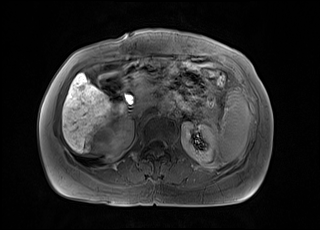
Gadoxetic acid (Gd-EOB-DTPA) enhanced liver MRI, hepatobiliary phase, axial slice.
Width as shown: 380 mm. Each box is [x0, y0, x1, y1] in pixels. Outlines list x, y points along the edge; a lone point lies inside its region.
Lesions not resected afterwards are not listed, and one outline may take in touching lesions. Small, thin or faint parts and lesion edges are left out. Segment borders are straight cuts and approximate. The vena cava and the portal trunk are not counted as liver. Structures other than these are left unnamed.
{"liver": "outline 79,74 83,74 91,85 102,92 107,97 111,105 106,123 107,129 110,134 109,142 96,145 92,139 89,140 84,143 82,151 77,151 69,145 62,130 63,106 70,86", "spleen": "outline 235,89 240,92 248,109 248,133 245,145 241,151 232,158 226,158 220,150 220,140 226,128 232,92", "right paraspinal muscle group (erector spinae)": "outline 128,161 133,163 137,170 142,168 142,164 146,164 150,168 150,172 144,175 143,180 136,182 128,181 126,183 112,183 102,180 95,172 98,169 115,170", "left paraspinal muscle group (erector spinae)": "(182, 175)", "focal liver lesion": "outline 98,131 105,131 107,132 110,136 109,142 107,143 101,143 98,145 94,144 93,138 96,132; in segment VI; 22 mm across on this slice; hypointense relative to the liver"}